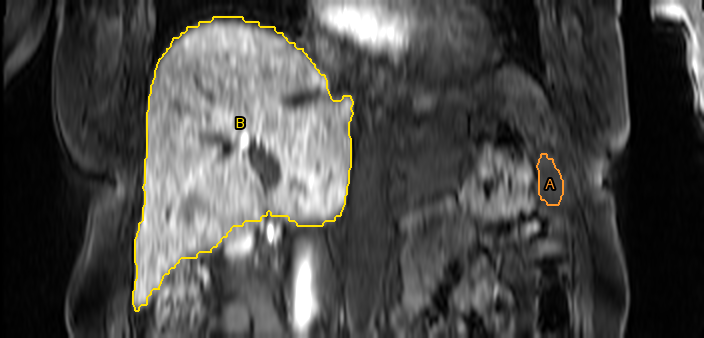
Gd-EOB-DTPA MRI, hepatobiliary phase, before liver resection, coronal reformatted image, with lettered outlines.
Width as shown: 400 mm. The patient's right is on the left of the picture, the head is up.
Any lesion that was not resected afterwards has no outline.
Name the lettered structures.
A: spleen
B: liver